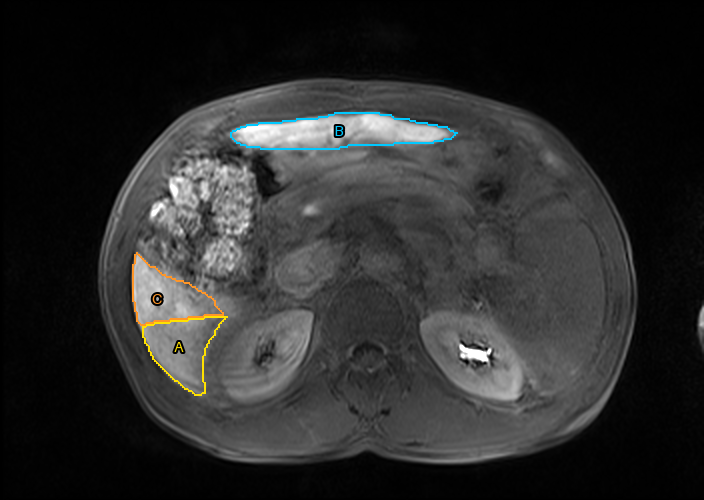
Gd-EOB-DTPA MRI, hepatobiliary phase, before liver resection, axial slice, with regions outlined and lettered.
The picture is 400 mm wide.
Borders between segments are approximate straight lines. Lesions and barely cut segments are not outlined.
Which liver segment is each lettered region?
A: S6
B: S3
C: S5